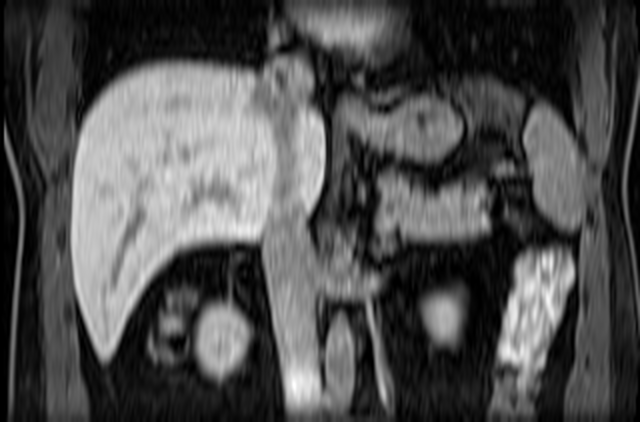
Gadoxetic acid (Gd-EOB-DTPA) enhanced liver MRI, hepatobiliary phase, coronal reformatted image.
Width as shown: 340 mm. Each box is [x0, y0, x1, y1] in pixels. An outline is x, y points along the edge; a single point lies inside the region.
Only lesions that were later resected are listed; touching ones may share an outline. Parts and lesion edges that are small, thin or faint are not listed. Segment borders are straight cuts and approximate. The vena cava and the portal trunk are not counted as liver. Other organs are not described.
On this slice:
- Liver: [72, 59, 281, 355] and [288, 106, 325, 203]
- Spleen: [526, 106, 581, 230]